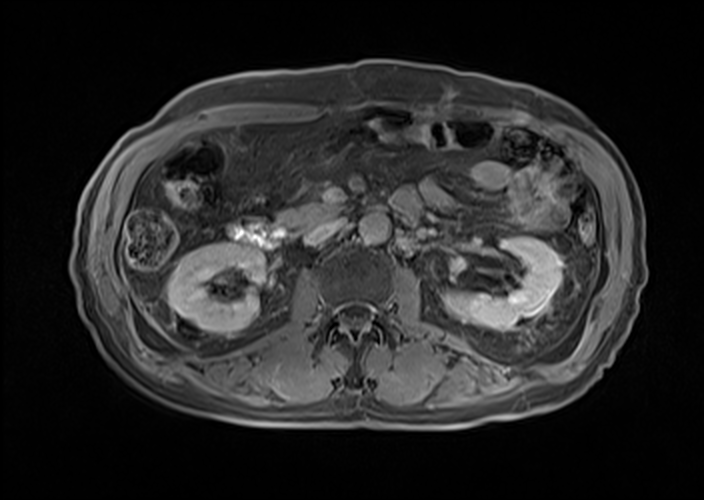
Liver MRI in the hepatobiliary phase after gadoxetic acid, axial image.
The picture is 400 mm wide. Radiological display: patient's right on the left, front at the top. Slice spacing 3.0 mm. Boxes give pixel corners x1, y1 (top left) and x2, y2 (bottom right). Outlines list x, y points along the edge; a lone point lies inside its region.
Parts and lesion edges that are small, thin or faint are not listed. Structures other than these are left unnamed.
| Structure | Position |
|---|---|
| right paraspinal muscle group | outline 298,342 313,350 316,372 320,354 332,348 349,358 349,371 334,377 317,403 275,393 252,403 208,381 216,366 259,368 272,352 |
| left paraspinal muscle group | outline 376,346 396,352 406,346 429,348 449,358 446,374 465,360 499,372 507,387 453,407 430,407 440,389 434,387 417,405 394,405 376,397 378,388 364,369 366,354 |